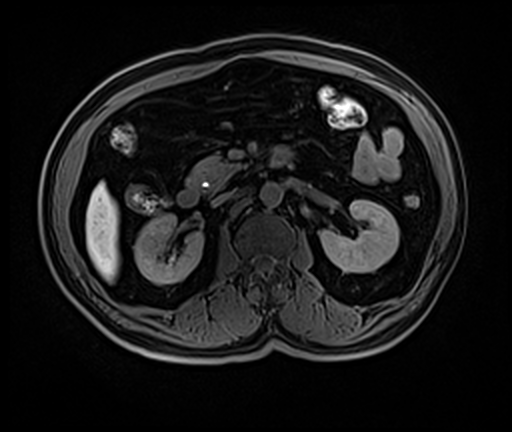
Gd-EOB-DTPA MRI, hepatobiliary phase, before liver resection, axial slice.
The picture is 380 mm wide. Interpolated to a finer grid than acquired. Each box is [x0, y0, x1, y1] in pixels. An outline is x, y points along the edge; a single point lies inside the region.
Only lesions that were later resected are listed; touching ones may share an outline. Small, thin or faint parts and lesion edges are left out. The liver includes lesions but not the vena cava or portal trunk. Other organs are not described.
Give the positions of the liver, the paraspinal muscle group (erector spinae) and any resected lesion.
The liver lies at outline 102,180 107,186 109,197 117,204 117,263 113,283 106,281 96,271 86,245 86,210 96,184. The right paraspinal muscle group (erector spinae) occupies outline 248,290 259,290 259,303 252,301 247,306 257,318 253,331 234,335 227,343 196,343 174,331 180,310 203,302 209,324 216,319 210,298 235,292 245,300. The left paraspinal muscle group (erector spinae) is seen at outline 276,284 289,288 288,298 309,290 317,294 315,301 324,308 333,300 355,310 361,318 361,331 337,341 314,341 286,327 282,323 286,302 276,301 272,295.
This slice passes through no resected lesion.